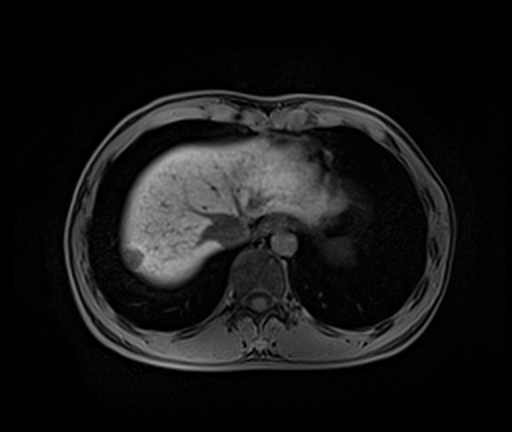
Preoperative liver MRI, hepatobiliary phase (gadoxetate), axial slice.
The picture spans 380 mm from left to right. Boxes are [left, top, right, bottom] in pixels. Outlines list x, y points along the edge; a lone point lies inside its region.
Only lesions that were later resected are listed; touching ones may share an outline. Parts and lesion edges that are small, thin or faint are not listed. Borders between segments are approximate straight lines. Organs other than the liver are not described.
Segment II lies at [226, 140, 341, 221]. Segment IV is seen at outline 184,146 225,146 225,157 237,186 237,213 210,213 154,167 162,156. Segment VII: [124, 232, 217, 281]. Segment VIII lies at outline 150,166 211,214 209,225 201,233 184,231 124,235 124,222 132,190. Liver lesion: [124, 248, 145, 269], lying in segment VII, longest diameter 17 mm here, hypointense to the surrounding liver.